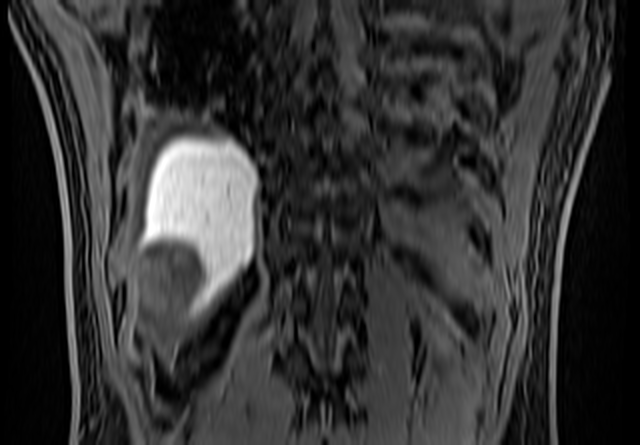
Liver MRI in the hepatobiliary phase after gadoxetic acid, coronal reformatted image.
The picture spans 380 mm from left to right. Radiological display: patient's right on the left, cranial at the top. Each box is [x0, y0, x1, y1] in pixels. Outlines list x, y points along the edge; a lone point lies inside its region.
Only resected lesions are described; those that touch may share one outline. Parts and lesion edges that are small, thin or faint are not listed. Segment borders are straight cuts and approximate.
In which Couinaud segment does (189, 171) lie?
Couinaud segment VII.
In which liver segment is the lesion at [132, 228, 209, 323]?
Couinaud segment VI.
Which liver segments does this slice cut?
Couinaud segments VI and VII.